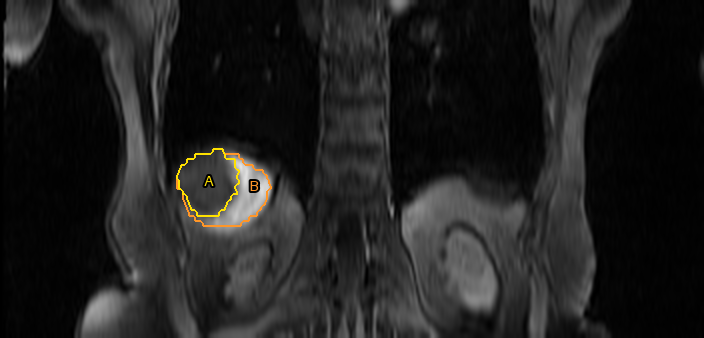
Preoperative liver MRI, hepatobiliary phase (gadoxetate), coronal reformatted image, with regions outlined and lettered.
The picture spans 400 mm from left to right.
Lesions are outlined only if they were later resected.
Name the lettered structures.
A: lesion (later resected)
B: liver